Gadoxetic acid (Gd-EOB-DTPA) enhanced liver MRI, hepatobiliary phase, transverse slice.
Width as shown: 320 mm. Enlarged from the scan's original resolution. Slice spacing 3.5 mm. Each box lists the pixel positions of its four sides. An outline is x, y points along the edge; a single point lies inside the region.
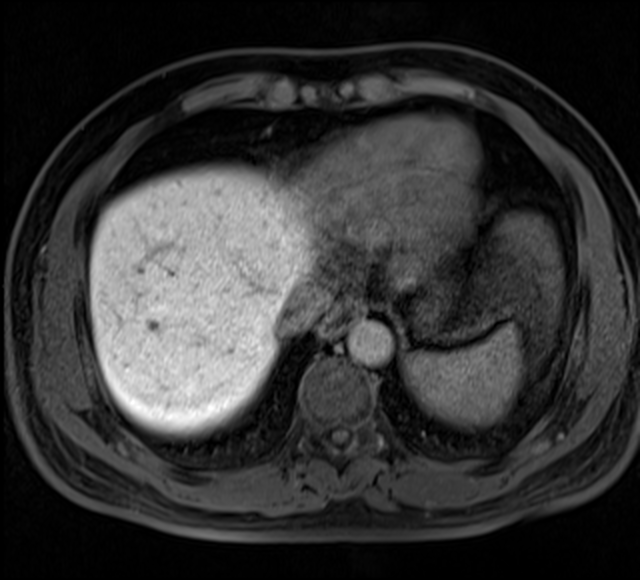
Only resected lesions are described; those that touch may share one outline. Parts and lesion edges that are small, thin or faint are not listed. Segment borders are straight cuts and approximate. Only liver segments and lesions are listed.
On this slice:
- Couinaud segment II: outline (290, 200) (299, 204) (301, 215) (303, 216) (303, 223) (305, 224) (305, 235) (307, 236) (307, 245) (305, 246) (307, 257) (305, 258) (305, 263)
- Couinaud segment IV: outline (200, 170) (251, 172) (289, 198) (303, 269) (283, 301) (124, 197) (146, 184)
- Couinaud segment VII: outline (268, 332) (273, 332) (275, 351) (257, 387) (227, 415) (199, 427) (154, 427) (136, 417) (108, 383) (108, 378) (114, 376)
- Couinaud segment VIII: outline (122, 198) (279, 300) (281, 307) (273, 329) (106, 379) (94, 335) (90, 266) (98, 224) (108, 208)